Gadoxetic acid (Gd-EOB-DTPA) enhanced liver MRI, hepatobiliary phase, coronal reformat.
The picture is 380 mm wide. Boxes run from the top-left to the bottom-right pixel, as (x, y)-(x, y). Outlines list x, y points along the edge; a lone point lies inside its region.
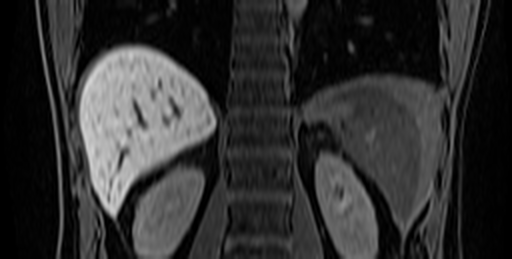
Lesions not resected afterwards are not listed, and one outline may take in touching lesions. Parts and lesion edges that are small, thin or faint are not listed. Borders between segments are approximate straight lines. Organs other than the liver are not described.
Segment VI occupies outline (79, 117) (215, 117) (215, 128) (212, 133) (205, 134) (204, 141) (182, 145) (169, 154) (168, 161) (145, 169) (131, 183) (119, 213) (111, 218) (88, 172) (88, 146) (80, 132). Segment VII: (80, 45)-(215, 116).
This slice passes through no resected lesion.